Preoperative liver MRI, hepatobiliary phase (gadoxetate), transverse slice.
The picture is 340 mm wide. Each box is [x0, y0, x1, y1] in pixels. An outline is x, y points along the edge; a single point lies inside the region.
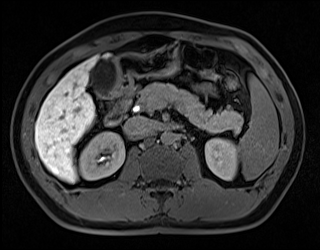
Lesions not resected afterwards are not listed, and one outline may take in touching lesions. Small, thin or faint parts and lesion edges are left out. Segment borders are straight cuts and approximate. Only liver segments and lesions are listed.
{"segment V (right anterior section, inferior)": "[39, 61, 94, 119]", "segment VI (right posterior section, inferior)": "[35, 117, 91, 182]"}
This slice passes through no resected lesion.